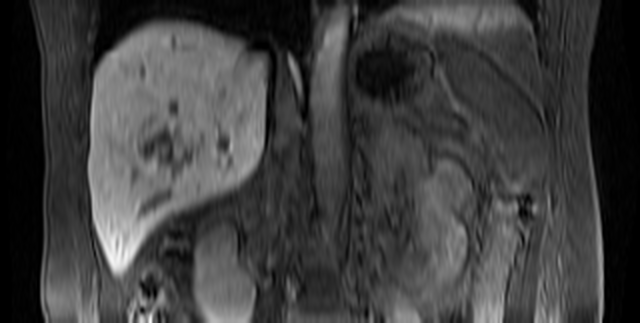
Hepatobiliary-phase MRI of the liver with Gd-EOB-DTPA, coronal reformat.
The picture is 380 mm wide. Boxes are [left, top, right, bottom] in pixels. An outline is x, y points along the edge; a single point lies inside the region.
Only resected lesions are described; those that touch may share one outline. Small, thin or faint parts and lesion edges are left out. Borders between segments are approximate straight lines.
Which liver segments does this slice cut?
Segments II, V, VI and VIII.
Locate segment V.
Outline 92,113 263,113 261,147 243,178 206,199 197,199 194,204 192,199 155,194 149,201 155,224 149,226 125,270 117,276 92,213.
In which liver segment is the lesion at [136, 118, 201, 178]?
Segment V.
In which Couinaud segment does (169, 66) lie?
Segment VIII.
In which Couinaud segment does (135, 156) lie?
Segment V.